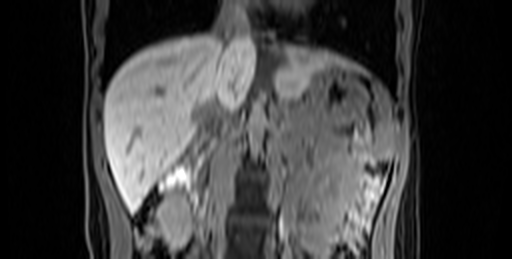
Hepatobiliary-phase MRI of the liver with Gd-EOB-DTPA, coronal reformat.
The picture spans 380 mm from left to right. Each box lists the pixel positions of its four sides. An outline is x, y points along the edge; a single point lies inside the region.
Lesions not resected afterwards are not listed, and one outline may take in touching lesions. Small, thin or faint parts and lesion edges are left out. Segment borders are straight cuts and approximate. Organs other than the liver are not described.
Segment I (caudate lobe) is seen at outline (237, 36) (246, 36) (253, 45) (253, 71) (239, 108) (226, 108) (216, 96) (216, 90) (224, 53) (230, 41) (235, 40). Segment II (left lateral section, superior) lies at (305, 58). Segment V (right anterior section, inferior): outline (106, 105) (193, 106) (191, 116) (195, 122) (195, 132) (191, 134) (179, 156) (151, 183) (137, 209) (130, 209) (112, 172) (104, 136). Segment VIII (right anterior section, superior): outline (175, 36) (214, 36) (219, 41) (223, 56) (217, 61) (219, 75) (215, 96) (194, 105) (106, 104) (112, 78) (130, 57) (148, 45) (156, 45) (159, 40) (173, 40).